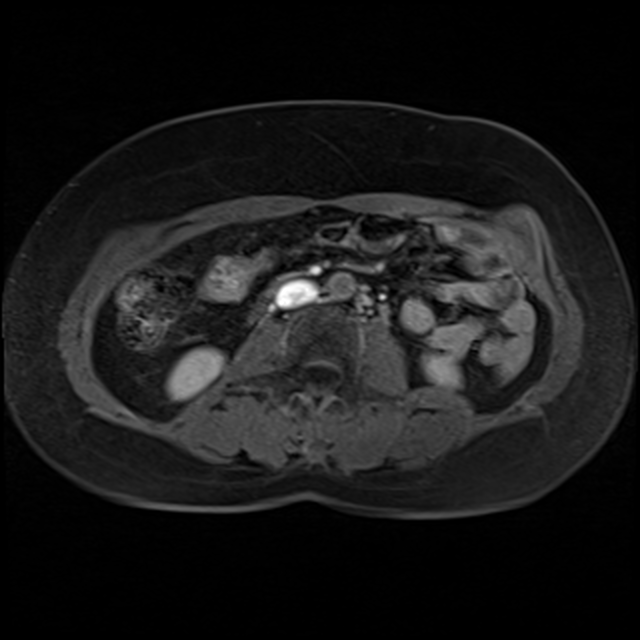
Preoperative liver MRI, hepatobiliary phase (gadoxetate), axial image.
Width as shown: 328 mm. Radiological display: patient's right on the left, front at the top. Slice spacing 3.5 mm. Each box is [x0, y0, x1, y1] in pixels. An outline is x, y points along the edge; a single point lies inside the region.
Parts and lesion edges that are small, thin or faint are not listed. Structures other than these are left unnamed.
The right paraspinal musculature occupies outline 226,398 249,398 268,416 282,408 289,410 301,430 299,447 286,453 281,465 268,465 265,461 254,461 243,449 229,455 208,455 203,449 184,445 178,432 208,412 225,410. The left paraspinal musculature lies at outline 370,404 391,406 408,418 455,412 461,418 461,429 445,449 421,463 404,465 386,457 371,467 344,469 330,453 330,446 322,441 320,426 332,412 351,412 359,418.